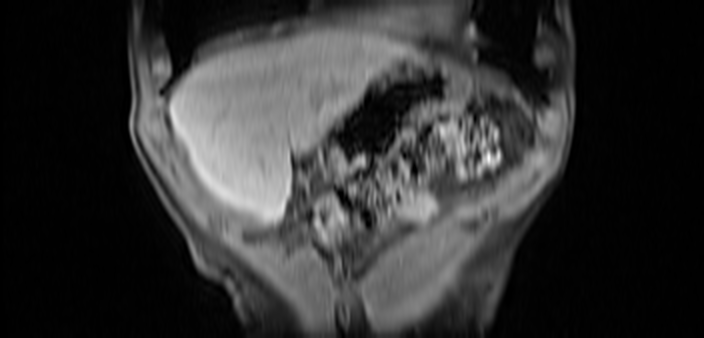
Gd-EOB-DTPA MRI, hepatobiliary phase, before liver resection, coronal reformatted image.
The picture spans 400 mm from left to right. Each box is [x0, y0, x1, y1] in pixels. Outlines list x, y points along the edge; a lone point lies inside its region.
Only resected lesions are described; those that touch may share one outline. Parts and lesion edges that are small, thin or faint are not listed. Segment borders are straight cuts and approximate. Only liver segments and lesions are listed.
Anatomy and findings:
- Segment II: outline 308,32 384,32 397,42 416,42 415,51 419,56 391,57 386,68 377,70 379,77 369,78 367,88 346,110 298,110 300,91 313,84 316,77 308,72
- Segment III: outline 297,111 343,111 329,130 323,133 321,141 310,142 311,151 303,152 301,157 292,152 290,146 292,122
- Segment IV: outline 303,32 307,72 315,77 297,96 289,143 291,194 283,215 275,221 252,210 233,210 234,202 190,162 172,116 190,116 192,107 208,98 219,74 250,61 255,42 286,42
- Segment VIII: outline 249,42 253,43 253,56 248,62 219,73 209,85 207,98 193,105 190,115 172,115 168,101 197,63 226,53 228,48 246,48
No lesion that was later resected is cut by this slice.